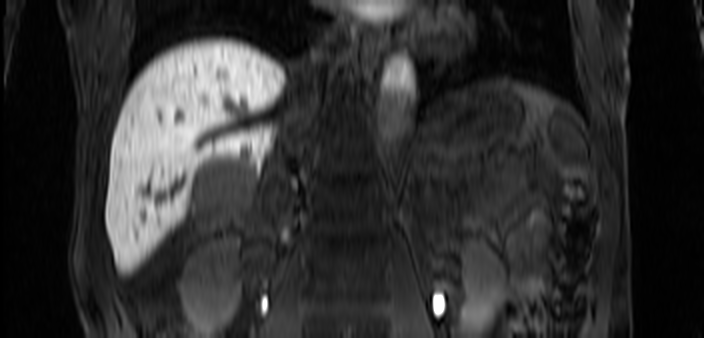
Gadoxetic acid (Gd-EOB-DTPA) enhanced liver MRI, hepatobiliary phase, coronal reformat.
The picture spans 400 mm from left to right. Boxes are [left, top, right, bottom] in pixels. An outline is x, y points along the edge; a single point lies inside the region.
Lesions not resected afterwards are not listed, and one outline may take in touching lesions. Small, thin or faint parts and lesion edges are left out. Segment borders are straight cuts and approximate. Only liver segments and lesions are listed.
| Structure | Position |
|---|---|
| S6 | outline 112,143 114,152 116,143 273,143 273,146 263,159 261,188 253,209 242,221 213,226 210,221 184,216 132,274 119,274 106,225 |
| S7 | outline 231,42 261,48 281,64 285,77 273,101 279,112 273,142 114,141 180,132 180,126 170,125 186,120 174,114 188,104 179,95 210,90 225,69 262,61 252,52 229,52 |
| S8 | outline 193,37 236,37 229,53 252,53 261,61 225,68 210,89 179,94 187,104 173,114 185,120 169,125 180,131 114,136 140,70 162,48 |
| lesion | outline 213,153 240,153 247,164 259,165 251,170 257,175 257,199 240,221 203,221 201,216 195,216 188,209 188,180 202,172 202,159 211,158; located in S6; 47 mm across on this slice; hypointense relative to the liver |